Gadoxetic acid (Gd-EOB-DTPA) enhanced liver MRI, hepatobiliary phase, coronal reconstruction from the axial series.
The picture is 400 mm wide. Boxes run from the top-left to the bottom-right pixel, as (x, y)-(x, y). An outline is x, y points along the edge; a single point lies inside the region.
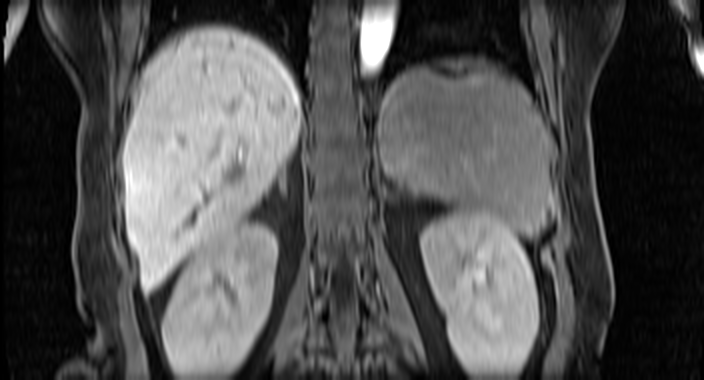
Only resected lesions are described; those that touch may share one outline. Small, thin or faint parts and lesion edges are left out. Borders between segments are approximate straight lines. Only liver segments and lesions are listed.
Located structures:
- Segment VI (right posterior section, inferior): (172, 210)
- Segment VII (right posterior section, superior): (214, 97)